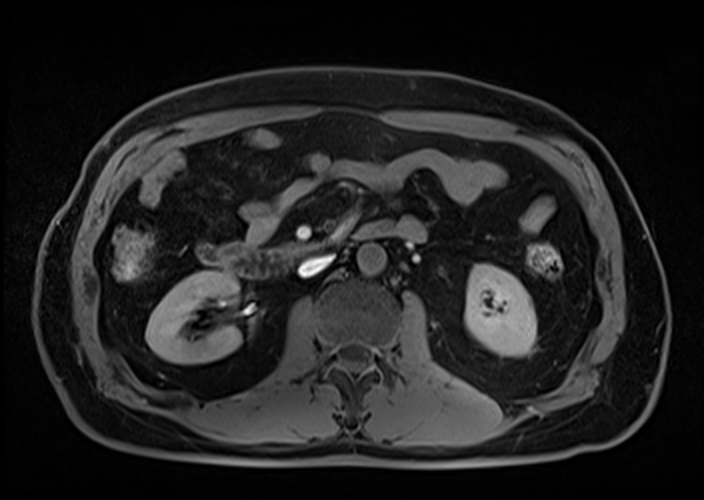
Hepatobiliary-phase MRI of the liver with Gd-EOB-DTPA, axial slice.
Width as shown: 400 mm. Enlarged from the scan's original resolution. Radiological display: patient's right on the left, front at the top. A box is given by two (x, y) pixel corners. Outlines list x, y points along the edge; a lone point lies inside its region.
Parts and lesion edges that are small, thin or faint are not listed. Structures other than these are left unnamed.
Right paraspinal muscle group: outline (310, 374) (315, 374) (318, 386) (333, 384) (341, 396) (341, 411) (335, 416) (337, 431) (329, 437) (303, 441) (238, 439) (206, 429) (194, 419) (194, 412) (204, 406) (241, 402) (282, 386) (305, 384). The left paraspinal muscle group lies at outline (398, 378) (402, 384) (419, 382) (491, 400) (501, 412) (501, 421) (493, 431) (457, 443) (396, 443) (389, 439) (374, 439) (364, 431) (366, 416) (362, 413) (362, 398) (376, 384) (393, 388).